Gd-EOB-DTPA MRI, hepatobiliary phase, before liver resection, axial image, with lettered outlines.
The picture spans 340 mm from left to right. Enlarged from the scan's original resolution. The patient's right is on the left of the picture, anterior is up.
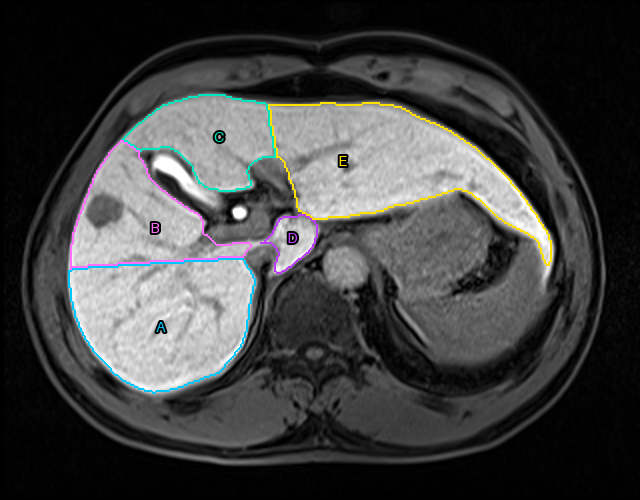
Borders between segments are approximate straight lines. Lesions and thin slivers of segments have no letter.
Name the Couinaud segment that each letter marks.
A: segment VII
B: segment VIII
C: segment IV
D: segment I
E: segment III